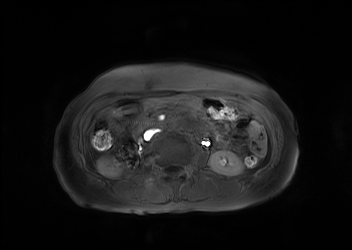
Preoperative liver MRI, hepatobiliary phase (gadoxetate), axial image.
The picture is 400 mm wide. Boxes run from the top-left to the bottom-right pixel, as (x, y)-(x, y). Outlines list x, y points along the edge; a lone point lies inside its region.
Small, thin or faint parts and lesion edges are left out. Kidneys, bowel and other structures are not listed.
Right back muscle group (paraspinal): (155, 192). Left back muscle group (paraspinal): (202, 188).